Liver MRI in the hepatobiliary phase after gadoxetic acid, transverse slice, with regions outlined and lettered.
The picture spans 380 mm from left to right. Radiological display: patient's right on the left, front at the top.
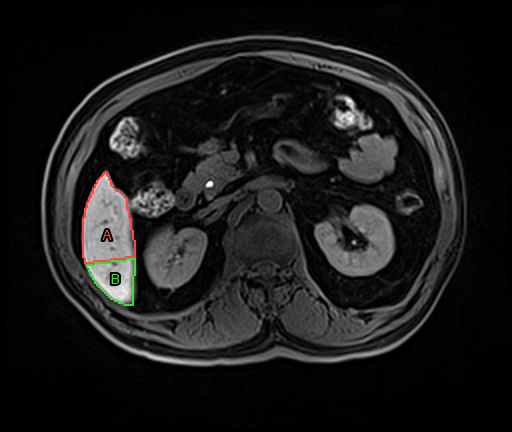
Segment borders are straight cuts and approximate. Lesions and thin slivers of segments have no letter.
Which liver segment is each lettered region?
A: segment 5
B: segment 6